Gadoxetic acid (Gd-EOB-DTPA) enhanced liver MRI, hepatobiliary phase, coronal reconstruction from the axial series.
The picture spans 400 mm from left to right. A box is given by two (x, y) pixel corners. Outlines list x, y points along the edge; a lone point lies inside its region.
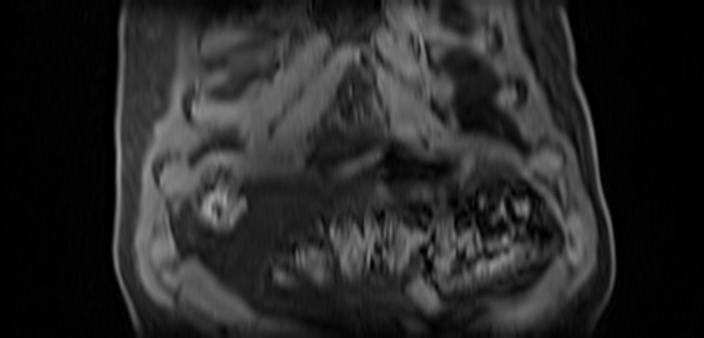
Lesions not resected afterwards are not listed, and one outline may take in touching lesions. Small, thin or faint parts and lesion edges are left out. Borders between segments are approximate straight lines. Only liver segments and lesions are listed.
{"segment III (left lateral section, inferior)": "(346, 168)"}